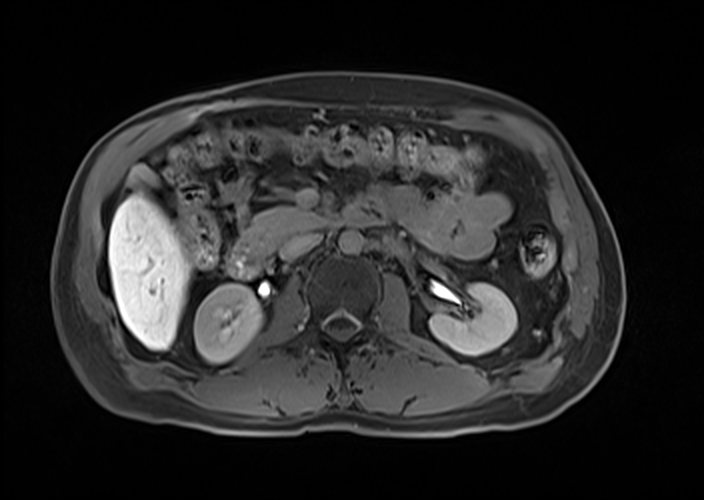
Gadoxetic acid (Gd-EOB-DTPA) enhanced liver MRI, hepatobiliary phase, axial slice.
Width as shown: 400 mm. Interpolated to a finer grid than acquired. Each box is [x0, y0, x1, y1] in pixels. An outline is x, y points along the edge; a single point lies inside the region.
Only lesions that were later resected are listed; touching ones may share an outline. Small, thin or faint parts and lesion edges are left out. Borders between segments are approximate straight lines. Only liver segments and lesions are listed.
{"segment 5": "outline 130,194 147,198 163,212 181,240 189,269 110,269 108,238 114,212", "segment 6": "outline 110,270 193,270 181,306 177,337 169,349 148,349 124,325 116,305"}